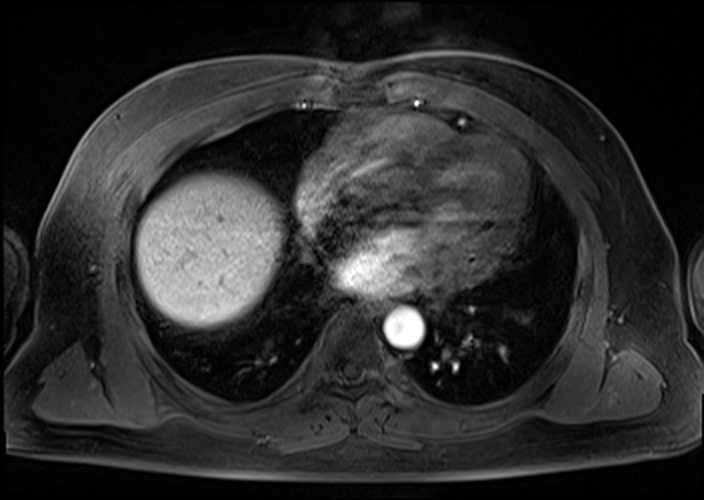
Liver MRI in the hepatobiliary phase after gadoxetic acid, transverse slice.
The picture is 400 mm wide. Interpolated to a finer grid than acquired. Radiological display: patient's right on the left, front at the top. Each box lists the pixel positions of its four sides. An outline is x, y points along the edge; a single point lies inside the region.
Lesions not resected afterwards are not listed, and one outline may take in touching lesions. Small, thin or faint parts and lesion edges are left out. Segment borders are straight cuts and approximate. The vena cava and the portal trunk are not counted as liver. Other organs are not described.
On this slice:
- Liver: left=140, top=180, right=271, bottom=321
No lesion that was later resected is cut by this slice.